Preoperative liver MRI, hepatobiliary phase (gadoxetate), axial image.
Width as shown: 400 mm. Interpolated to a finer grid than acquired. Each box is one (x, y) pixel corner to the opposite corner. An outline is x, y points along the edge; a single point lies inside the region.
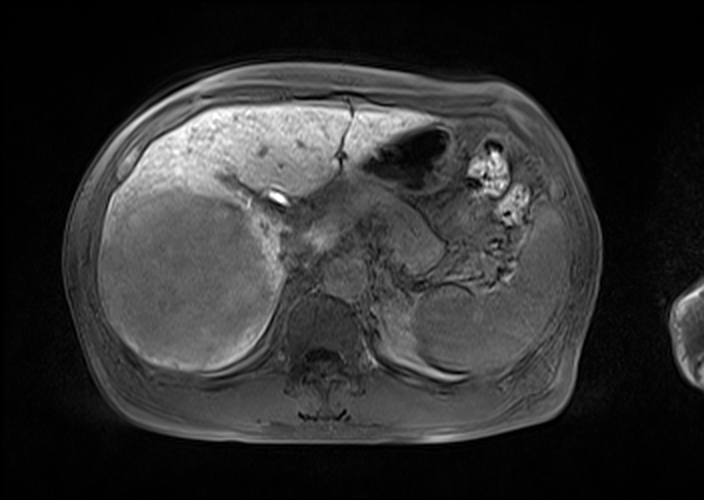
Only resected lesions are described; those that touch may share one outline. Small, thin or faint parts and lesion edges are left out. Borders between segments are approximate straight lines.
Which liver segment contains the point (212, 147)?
Couinaud segment VIII.
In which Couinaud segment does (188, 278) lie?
Couinaud segment VII.
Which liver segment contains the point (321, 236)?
Couinaud segment I.
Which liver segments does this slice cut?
Couinaud segments I, III, IV, VII and VIII.
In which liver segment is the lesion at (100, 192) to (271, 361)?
Couinaud segment VII.
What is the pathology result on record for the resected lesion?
Hepatocellular carcinoma.